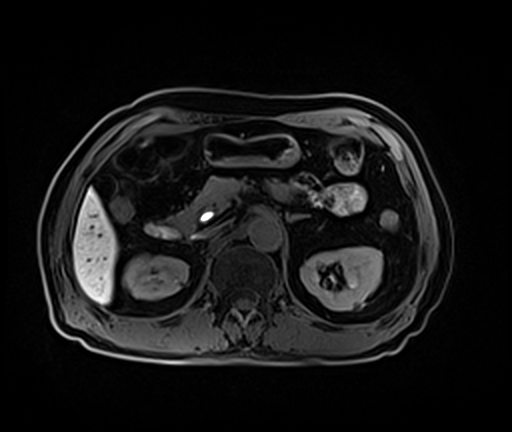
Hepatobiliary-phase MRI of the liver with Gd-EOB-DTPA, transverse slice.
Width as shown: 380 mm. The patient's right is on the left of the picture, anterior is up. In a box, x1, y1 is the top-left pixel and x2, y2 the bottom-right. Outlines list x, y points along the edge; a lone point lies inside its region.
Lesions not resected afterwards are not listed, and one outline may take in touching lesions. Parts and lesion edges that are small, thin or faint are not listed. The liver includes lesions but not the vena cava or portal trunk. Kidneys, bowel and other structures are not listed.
The liver is seen at outline 88,190 93,190 97,196 115,240 111,295 105,303 92,299 84,291 74,267 76,224. The right back muscle group (paraspinal) lies at outline 194,310 207,310 213,314 216,326 235,322 241,337 236,337 235,343 228,339 227,347 217,351 156,351 130,349 112,335 116,324 173,328. The left back muscle group (paraspinal) occupies outline 284,312 301,316 324,332 357,334 361,338 361,343 351,351 286,351 268,347 261,341 254,341 248,337 248,330 254,322 269,322 274,314.